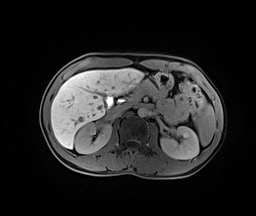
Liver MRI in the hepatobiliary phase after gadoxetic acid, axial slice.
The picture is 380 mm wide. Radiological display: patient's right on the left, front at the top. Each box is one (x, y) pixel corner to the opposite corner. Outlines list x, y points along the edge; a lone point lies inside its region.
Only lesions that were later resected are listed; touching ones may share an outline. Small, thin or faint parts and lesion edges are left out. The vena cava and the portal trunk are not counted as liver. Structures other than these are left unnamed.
The liver is seen at outline 120,69 134,69 142,73 142,77 130,88 120,93 116,94 104,92 102,94 102,107 104,110 104,113 96,119 86,122 76,130 73,136 71,148 64,146 56,137 51,121 52,104 61,86 73,76 83,72 95,70. The spleen lies at (198, 105) to (214, 145). The right back muscle group (paraspinal) occupies (77, 155) to (128, 170). The left back muscle group (paraspinal) occupies (136, 156) to (188, 173).